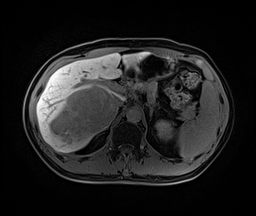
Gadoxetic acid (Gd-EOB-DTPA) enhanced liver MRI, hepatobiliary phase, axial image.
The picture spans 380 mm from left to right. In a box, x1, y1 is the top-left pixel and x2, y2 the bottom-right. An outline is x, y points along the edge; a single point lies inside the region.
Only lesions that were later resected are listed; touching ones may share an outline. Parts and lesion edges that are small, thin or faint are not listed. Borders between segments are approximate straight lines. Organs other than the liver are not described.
Segment III lies at outline 140,52 148,52 148,54 137,62 135,65 127,67 123,62 122,56 126,54 133,54. Segment IV: outline 113,53 117,53 120,56 120,59 117,65 117,68 120,71 120,74 114,78 100,77 93,69 88,60. Segment VII occupies outline 40,99 113,106 117,107 116,115 115,118 107,126 97,130 81,147 67,152 60,151 55,149 48,143 42,135 37,113 37,106. Segment VIII lies at outline 82,60 87,60 92,69 99,77 99,83 113,96 116,101 117,106 40,98 47,86 50,78 56,71 71,63. The focal liver lesion occupies outline 92,86 101,87 113,99 116,106 115,118 107,126 98,129 87,137 79,140 68,139 61,135 54,133 50,128 50,122 62,110 67,97 79,89 89,88, lying in segment VII, extending into segment VIII, 104 mm across on this slice, darker than the surrounding parenchyma.